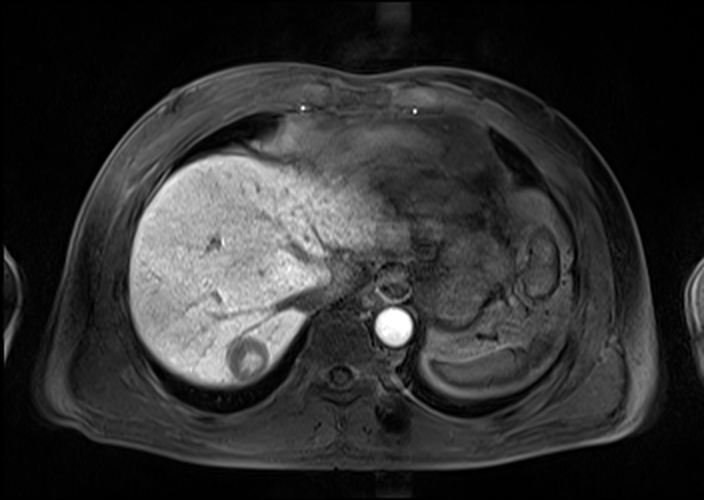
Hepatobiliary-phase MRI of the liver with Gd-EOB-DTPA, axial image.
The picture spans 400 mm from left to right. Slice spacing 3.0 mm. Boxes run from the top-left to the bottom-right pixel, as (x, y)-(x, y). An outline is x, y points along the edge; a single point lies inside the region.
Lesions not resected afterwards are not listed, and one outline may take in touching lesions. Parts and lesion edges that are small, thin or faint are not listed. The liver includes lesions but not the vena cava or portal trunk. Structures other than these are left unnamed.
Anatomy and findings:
- Liver: (130, 156)-(377, 385)
- Spleen: (444, 354)-(519, 379)
- Lesion: (226, 336)-(267, 381); 27 mm across on this slice; hypointense relative to the liver